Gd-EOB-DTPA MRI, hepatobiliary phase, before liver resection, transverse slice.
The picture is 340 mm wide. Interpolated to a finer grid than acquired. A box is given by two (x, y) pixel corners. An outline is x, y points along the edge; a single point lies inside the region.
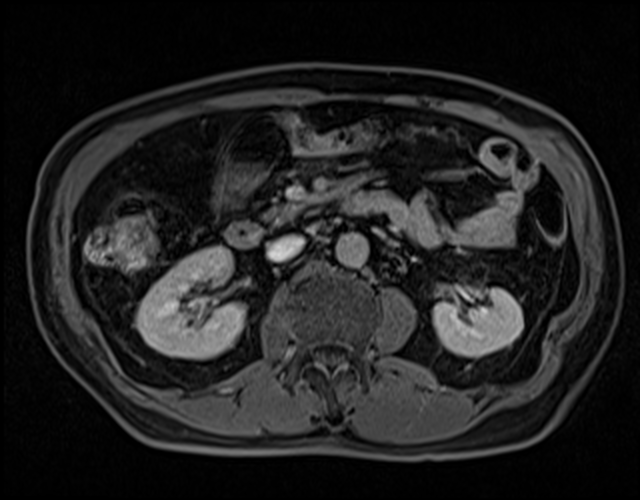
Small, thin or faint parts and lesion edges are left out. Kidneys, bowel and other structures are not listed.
The right paraspinal muscle group is seen at outline (260, 378) (281, 380) (292, 394) (296, 384) (305, 380) (325, 398) (327, 413) (312, 415) (311, 431) (303, 435) (252, 435) (206, 427) (180, 409) (180, 402) (204, 396) (229, 394) (237, 400) (250, 382). Left paraspinal muscle group: outline (386, 378) (411, 382) (418, 390) (465, 392) (475, 402) (475, 413) (459, 429) (437, 437) (366, 437) (352, 421) (354, 412) (342, 405) (340, 390) (344, 384) (351, 384) (367, 392) (374, 380).